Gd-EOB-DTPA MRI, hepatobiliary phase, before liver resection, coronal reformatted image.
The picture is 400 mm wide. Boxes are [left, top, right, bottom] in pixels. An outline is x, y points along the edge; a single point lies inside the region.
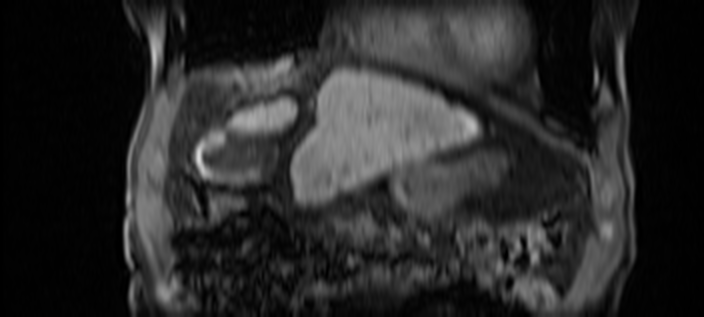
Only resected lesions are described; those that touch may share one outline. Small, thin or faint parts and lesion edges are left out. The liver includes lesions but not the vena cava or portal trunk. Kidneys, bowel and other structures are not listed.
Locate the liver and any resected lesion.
The liver occupies outline 277,100 292,100 295,107 293,120 287,122 284,131 230,130 237,111 244,111 247,106 274,106 and outline 335,69 374,69 397,79 420,79 453,111 473,117 473,135 461,136 448,147 437,147 427,157 409,157 406,163 381,168 370,179 337,184 326,205 301,205 292,178 294,154 318,125 318,96.
No resected lesion lies on this slice.